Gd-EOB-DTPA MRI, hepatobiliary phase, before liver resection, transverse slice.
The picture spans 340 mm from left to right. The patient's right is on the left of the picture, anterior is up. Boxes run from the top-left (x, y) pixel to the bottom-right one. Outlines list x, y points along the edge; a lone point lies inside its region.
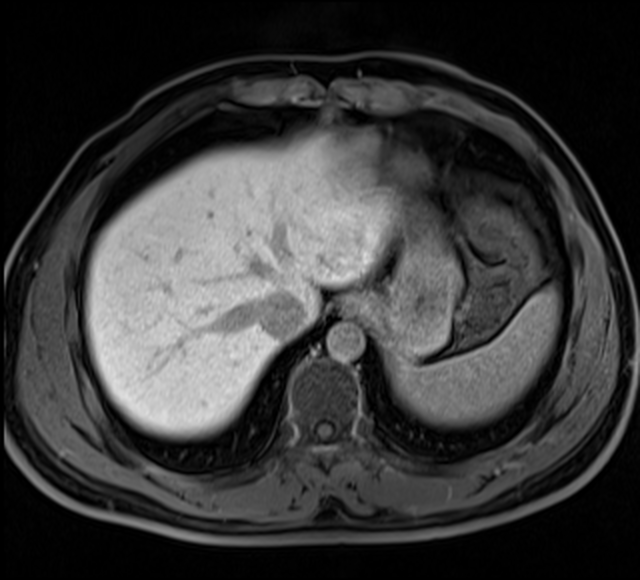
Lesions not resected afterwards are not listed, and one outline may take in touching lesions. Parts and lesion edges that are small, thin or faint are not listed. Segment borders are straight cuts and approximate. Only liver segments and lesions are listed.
Segment I (caudate lobe): outline 292,278 305,278 317,286 317,289 319,290 319,309 317,310 315,319 308,321 302,304 289,291 284,289 284,284. Segment II (left lateral section, superior) occupies outline 314,138 327,140 337,152 341,167 385,194 393,206 389,229 373,263 359,277 337,285 316,285 300,277 286,150. Segment IV (left medial section) occupies outline 228,150 285,150 299,277 288,279 283,287 154,189 156,184 194,160. Segment VII (right posterior section, superior): outline 238,318 257,318 257,325 275,340 275,349 259,368 239,407 217,427 189,435 148,429 132,419 112,397 96,361 92,334. Segment VIII (right anterior section, superior) lies at outline 152,188 281,286 259,302 257,317 131,331 90,331 88,290 96,246 104,230.
This slice passes through no resected lesion.